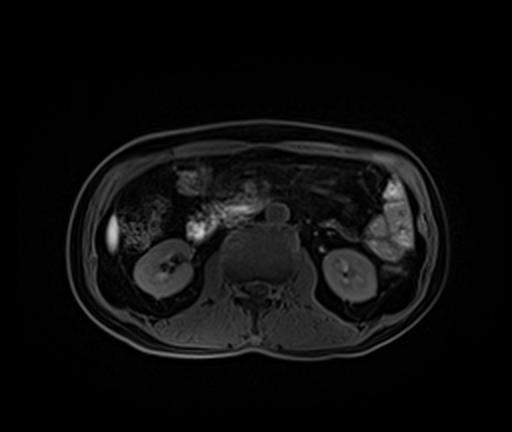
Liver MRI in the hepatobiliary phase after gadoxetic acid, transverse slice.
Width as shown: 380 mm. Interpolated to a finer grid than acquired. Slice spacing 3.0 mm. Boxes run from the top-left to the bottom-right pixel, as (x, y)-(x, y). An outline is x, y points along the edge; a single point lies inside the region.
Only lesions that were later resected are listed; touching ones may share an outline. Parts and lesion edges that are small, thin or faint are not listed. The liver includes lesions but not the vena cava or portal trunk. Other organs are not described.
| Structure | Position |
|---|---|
| liver | (108, 218)-(117, 247) |
| right paraspinal musculature | (158, 298)-(251, 347) |
| left paraspinal musculature | (262, 308)-(355, 349) |
No resected lesion lies on this slice.